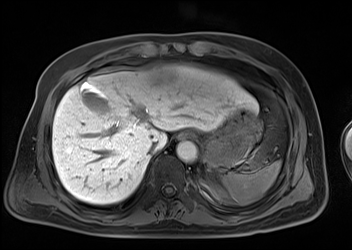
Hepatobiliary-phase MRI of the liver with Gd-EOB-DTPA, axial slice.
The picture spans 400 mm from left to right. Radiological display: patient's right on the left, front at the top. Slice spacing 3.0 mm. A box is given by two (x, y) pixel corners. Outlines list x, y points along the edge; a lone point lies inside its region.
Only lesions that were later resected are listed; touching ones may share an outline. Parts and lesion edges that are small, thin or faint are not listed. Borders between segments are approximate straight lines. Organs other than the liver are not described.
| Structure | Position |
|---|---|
| S1 | outline (153, 128) (156, 128) (159, 131) (164, 132) (167, 135) (167, 139) (165, 144) (159, 150) (157, 149) (158, 145) (156, 143) (153, 142) (151, 144) (150, 144) (149, 141) (146, 137) (148, 133) |
| S2 | outline (165, 64) (187, 65) (202, 71) (216, 71) (232, 77) (246, 91) (245, 92) (257, 102) (259, 107) (257, 112) (238, 109) (225, 118) (211, 132) (195, 127) (170, 130) (157, 127) (136, 71) (145, 71) |
| S4 | outline (124, 71) (135, 72) (138, 80) (155, 126) (147, 134) (145, 131) (141, 131) (137, 127) (113, 114) (110, 111) (114, 105) (110, 95) (94, 84) (89, 83) (87, 80) (97, 75) (108, 75) |
| S7 | outline (139, 153) (147, 153) (149, 156) (143, 177) (138, 185) (125, 198) (124, 197) (118, 202) (111, 202) (108, 204) (96, 204) (73, 196) (61, 183) (54, 163) (54, 160) |
| S8 | outline (69, 89) (79, 97) (85, 107) (103, 116) (109, 111) (141, 132) (145, 132) (145, 137) (151, 145) (149, 150) (144, 153) (53, 159) (51, 147) (55, 113) (64, 94) |